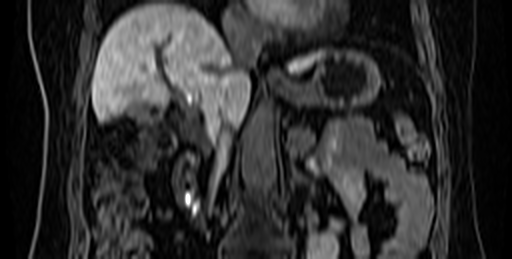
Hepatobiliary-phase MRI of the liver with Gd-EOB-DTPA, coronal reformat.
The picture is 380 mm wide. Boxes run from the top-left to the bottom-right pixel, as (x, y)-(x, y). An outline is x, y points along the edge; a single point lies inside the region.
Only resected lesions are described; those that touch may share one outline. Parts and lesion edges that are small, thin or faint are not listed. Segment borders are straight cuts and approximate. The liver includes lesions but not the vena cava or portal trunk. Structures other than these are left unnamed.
The liver lies at box (92, 0)-(251, 128) and outline (310, 53) (321, 53) (321, 55) (320, 56) (318, 56) (316, 60) (312, 60) (311, 61) (311, 63) (307, 65) (307, 67) (306, 68) (302, 68) (300, 72) (291, 72) (290, 71) (290, 69) (288, 67) (288, 65) (290, 63) (290, 61) (294, 61) (296, 59) (296, 57) (308, 57) (310, 55).
This slice passes through no resected lesion.